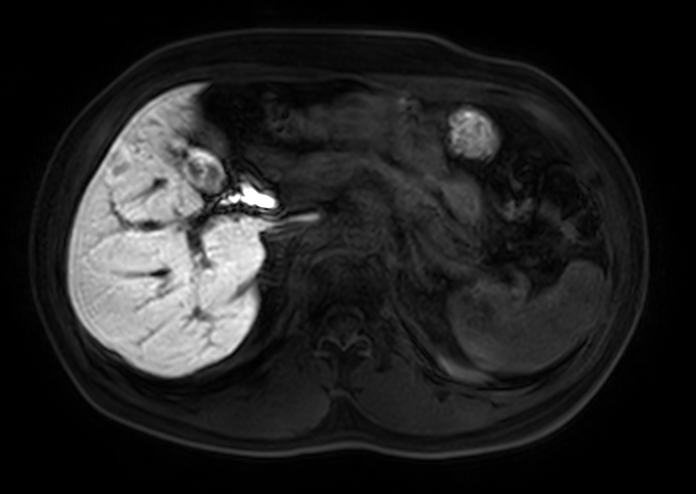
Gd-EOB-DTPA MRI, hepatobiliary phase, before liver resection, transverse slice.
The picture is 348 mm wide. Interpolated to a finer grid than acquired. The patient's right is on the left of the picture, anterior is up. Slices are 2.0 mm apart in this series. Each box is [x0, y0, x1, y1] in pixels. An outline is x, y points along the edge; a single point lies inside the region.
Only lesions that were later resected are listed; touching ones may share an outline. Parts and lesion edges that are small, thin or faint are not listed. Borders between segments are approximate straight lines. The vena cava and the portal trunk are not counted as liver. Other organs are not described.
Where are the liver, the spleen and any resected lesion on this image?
The liver is seen at outline 188,84 201,86 187,104 189,131 163,149 201,202 183,226 195,271 210,263 202,238 216,220 312,212 319,219 260,229 257,309 241,341 215,363 162,375 126,363 86,327 70,291 68,250 86,192 130,120. The spleen lies at [448, 262, 601, 369]. Hepatic lesion: [100, 140, 135, 185], located in Couinaud segment V, measuring 24 mm on this slice.